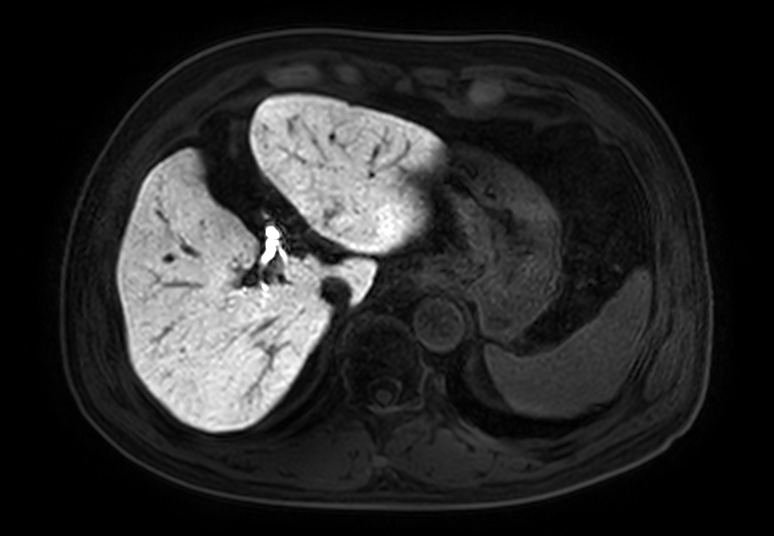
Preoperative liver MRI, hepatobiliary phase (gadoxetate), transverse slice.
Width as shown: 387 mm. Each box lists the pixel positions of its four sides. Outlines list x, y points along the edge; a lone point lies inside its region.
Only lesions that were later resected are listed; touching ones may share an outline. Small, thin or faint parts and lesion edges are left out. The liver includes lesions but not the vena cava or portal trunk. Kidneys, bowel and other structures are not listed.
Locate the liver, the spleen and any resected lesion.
The liver occupies outline (186, 152) (199, 152) (213, 201) (259, 240) (259, 257) (243, 276) (248, 286) (269, 286) (292, 260) (310, 256) (330, 264) (365, 258) (377, 268) (359, 301) (350, 299) (341, 279) (321, 280) (329, 313) (299, 371) (263, 411) (233, 427) (180, 417) (142, 385) (130, 361) (120, 299) (126, 234) (144, 184) and outline (278, 92) (303, 92) (342, 104) (355, 102) (376, 114) (411, 122) (425, 132) (431, 140) (427, 159) (421, 163) (410, 161) (395, 170) (399, 185) (415, 190) (421, 200) (419, 223) (375, 253) (350, 251) (343, 243) (318, 231) (266, 179) (256, 159) (250, 135) (252, 114) (256, 108) (267, 106). The spleen lies at outline (638, 272) (649, 276) (645, 327) (641, 328) (635, 351) (617, 381) (599, 399) (569, 413) (524, 411) (523, 407) (506, 401) (484, 363) (484, 348) (499, 346) (502, 352) (511, 352) (516, 358) (545, 358) (599, 318) (602, 306).
This slice passes through no resected lesion.